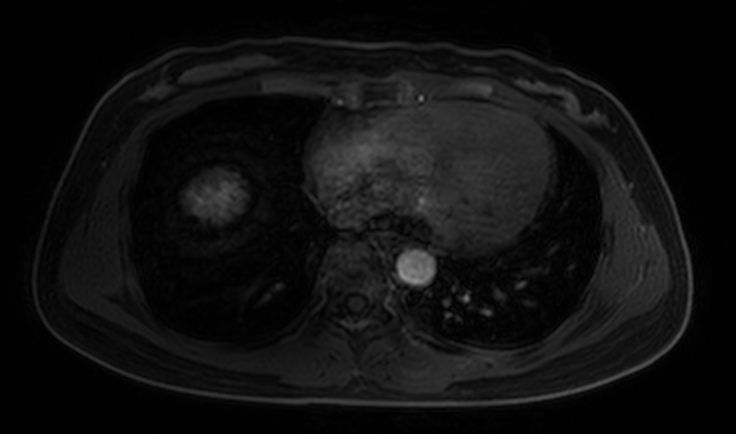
Gadoxetic acid (Gd-EOB-DTPA) enhanced liver MRI, hepatobiliary phase, axial slice.
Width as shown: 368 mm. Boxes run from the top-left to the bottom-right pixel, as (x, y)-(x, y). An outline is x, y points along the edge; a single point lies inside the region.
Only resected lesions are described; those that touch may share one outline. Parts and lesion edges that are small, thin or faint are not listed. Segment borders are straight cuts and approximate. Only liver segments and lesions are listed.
Findings:
- Segment VIII (right anterior section, superior): (184, 168)-(245, 223)
This slice passes through no resected lesion.